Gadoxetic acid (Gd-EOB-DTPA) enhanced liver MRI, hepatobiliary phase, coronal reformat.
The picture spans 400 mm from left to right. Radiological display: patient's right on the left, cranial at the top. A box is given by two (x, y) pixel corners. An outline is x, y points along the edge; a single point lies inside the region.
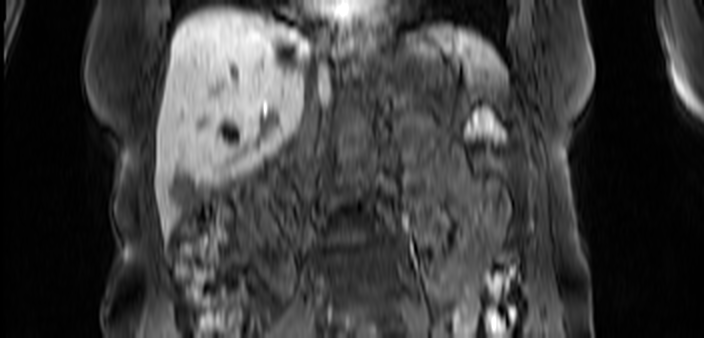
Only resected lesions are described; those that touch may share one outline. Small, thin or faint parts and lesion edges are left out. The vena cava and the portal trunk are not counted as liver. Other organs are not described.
The liver is seen at outline (196, 11) (245, 11) (275, 32) (304, 37) (309, 43) (307, 93) (297, 130) (275, 149) (273, 157) (263, 159) (253, 170) (253, 178) (213, 184) (194, 210) (185, 210) (173, 223) (166, 241) (154, 188) (156, 128) (170, 43) (182, 22) and outline (323, 63) (329, 70) (329, 77) (331, 80) (329, 85) (329, 93) (331, 98) (327, 101) (326, 105) (322, 104) (318, 93) (318, 70) (322, 67). The liver lesion occupies outline (179, 164) (184, 164) (193, 175) (197, 194) (201, 196) (194, 210) (185, 210) (182, 205) (175, 205) (166, 188) (170, 183) (172, 170), 28 mm across on this slice, darker than the surrounding parenchyma.